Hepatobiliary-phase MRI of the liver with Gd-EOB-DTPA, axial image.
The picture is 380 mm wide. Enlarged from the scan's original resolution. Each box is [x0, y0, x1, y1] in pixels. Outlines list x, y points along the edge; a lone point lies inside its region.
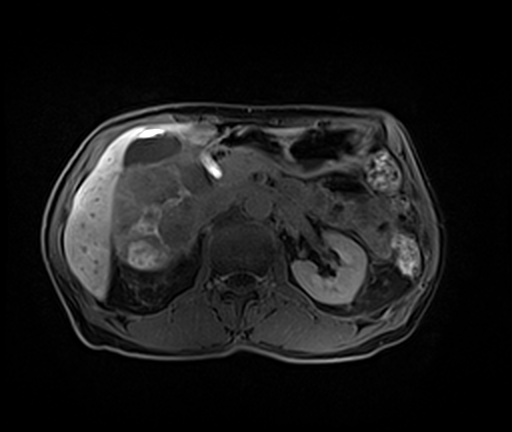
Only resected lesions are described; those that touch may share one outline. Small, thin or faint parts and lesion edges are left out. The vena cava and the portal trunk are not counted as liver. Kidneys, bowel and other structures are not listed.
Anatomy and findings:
- Liver: [66, 124, 211, 297] and [262, 126, 307, 137]
- Right paraspinal musculature: [128, 294, 235, 347]
- Left paraspinal musculature: [246, 300, 357, 349]
- Liver lesion: [112, 162, 205, 269]; measuring 92 mm on this slice; hypointense to the surrounding liver